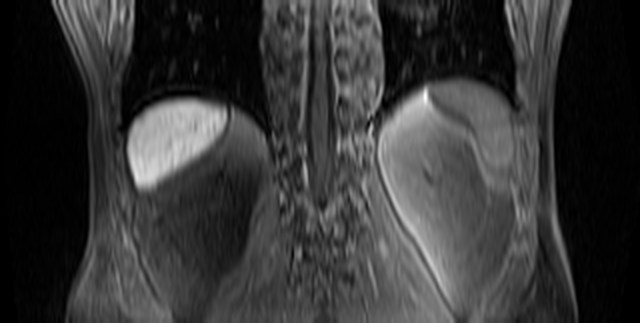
Hepatobiliary-phase MRI of the liver with Gd-EOB-DTPA, coronal reformatted image.
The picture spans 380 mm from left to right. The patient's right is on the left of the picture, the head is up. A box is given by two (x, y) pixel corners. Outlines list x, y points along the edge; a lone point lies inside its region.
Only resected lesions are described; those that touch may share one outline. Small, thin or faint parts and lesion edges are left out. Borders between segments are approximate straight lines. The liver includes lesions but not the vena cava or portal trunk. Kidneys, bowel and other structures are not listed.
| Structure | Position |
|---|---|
| liver | (128, 101)-(225, 186) |
| spleen | outline (451, 76) (478, 81) (509, 102) (515, 147) (510, 171) (493, 171) (488, 160) (480, 160) (476, 127) (464, 115) (443, 110) (430, 94) (433, 81) |
No resected lesion lies on this slice.